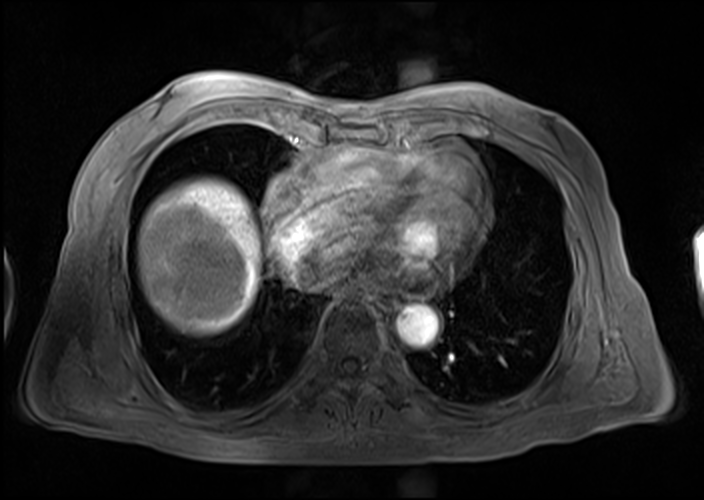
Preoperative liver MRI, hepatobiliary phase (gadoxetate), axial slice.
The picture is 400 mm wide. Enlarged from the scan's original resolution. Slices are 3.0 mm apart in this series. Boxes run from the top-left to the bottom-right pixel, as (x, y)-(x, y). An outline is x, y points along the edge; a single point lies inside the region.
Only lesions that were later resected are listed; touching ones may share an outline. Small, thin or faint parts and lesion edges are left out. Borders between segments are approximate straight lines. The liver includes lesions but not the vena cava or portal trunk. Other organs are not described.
Liver: outline (194, 180) (215, 180) (239, 192) (251, 208) (261, 242) (261, 281) (251, 307) (233, 325) (207, 335) (174, 331) (156, 315) (142, 291) (136, 255) (140, 228) (154, 200) (164, 190). The lesion lies at outline (176, 204) (203, 206) (231, 228) (241, 251) (247, 256) (249, 289) (243, 305) (229, 319) (194, 321) (176, 317) (164, 313) (148, 293) (142, 271) (146, 236) (152, 218), lying in segment VIII, partly also segment VII, measuring 73 mm on this slice, hypointense to the surrounding liver.